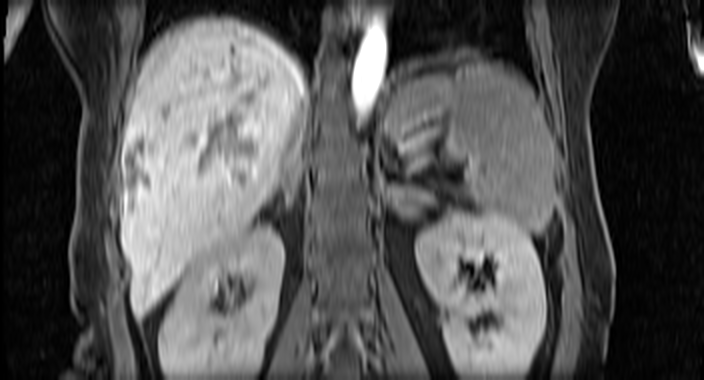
Gd-EOB-DTPA MRI, hepatobiliary phase, before liver resection, coronal reconstruction from the axial series.
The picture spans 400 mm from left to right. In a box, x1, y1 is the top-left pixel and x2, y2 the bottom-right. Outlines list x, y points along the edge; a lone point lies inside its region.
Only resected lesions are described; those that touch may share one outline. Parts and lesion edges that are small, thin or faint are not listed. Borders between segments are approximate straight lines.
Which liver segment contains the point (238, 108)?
Segment VII (right posterior section, superior).
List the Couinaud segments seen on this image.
Segments VI, VII and VIII.
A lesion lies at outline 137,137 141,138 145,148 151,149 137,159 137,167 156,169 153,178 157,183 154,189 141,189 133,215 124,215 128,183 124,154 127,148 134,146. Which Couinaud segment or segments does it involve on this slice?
Segment VI, partly also segment VII.
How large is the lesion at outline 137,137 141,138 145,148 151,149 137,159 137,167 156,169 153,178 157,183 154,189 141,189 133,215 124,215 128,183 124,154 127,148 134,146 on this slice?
About 46 mm.
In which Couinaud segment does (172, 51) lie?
Segment VIII (right anterior section, superior).
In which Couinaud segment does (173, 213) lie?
Segment VI (right posterior section, inferior).
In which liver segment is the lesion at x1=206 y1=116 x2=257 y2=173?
Segment VII.
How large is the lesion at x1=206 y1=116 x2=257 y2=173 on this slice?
About 39 mm.